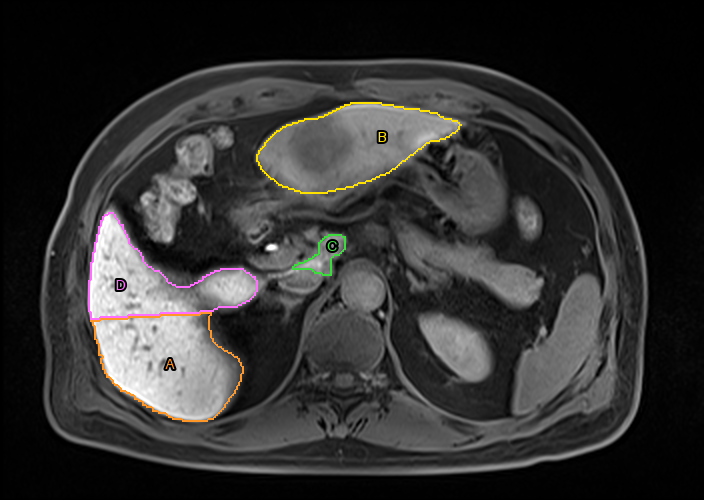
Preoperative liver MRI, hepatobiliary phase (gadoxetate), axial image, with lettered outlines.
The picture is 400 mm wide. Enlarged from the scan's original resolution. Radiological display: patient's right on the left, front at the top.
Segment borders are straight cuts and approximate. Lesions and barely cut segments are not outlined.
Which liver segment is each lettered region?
A: Couinaud segment VI
B: Couinaud segment III
C: Couinaud segment I
D: Couinaud segment V